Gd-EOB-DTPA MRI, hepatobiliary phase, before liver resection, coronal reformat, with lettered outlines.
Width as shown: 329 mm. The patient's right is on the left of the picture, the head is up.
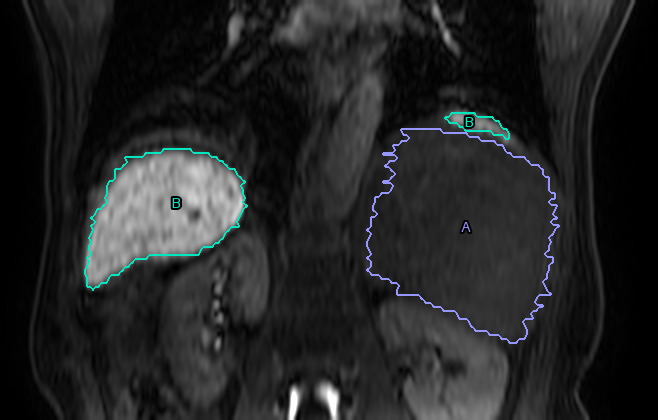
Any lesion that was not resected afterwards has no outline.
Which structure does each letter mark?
A: spleen
B: liver